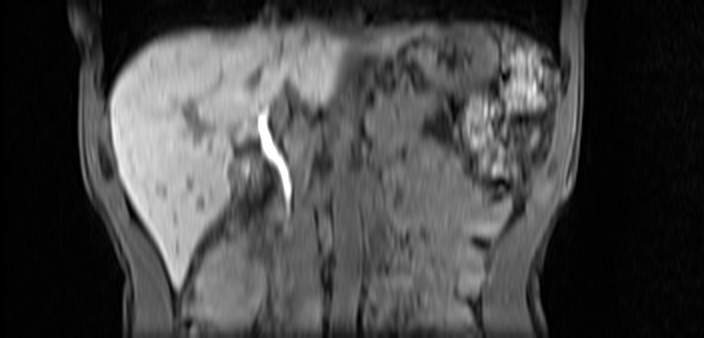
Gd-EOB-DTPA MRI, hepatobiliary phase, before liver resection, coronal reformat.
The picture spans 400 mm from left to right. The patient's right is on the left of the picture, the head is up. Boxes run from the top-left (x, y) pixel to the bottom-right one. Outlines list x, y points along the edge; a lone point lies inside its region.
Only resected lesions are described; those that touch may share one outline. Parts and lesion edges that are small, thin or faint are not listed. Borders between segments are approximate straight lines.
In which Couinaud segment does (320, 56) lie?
Segment II.
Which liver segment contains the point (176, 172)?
Segment V.
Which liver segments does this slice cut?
Segments II, IV, V and VIII.
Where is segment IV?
Outline 262,32 301,32 301,40 291,83 285,83 258,115 262,93.
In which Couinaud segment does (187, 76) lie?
Segment VIII.
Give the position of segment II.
Box (292, 32) to (345, 94) and point (386, 39).